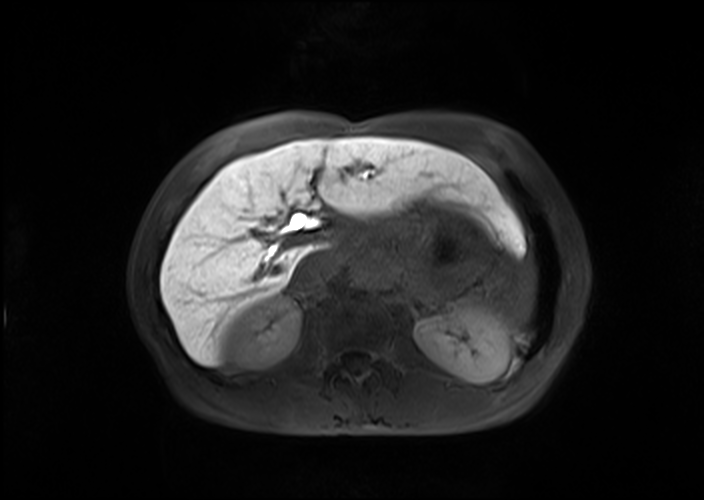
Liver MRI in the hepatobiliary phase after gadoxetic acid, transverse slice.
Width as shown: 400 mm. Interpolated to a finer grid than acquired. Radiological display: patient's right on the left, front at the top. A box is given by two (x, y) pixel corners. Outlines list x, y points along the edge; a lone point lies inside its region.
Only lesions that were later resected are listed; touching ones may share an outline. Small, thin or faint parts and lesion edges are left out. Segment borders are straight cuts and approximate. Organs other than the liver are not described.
Couinaud segment III occupies outline (360, 136) (413, 138) (447, 146) (471, 158) (495, 182) (521, 222) (525, 236) (523, 253) (518, 255) (502, 245) (469, 211) (435, 197) (412, 197) (397, 209) (375, 217) (358, 217) (332, 207) (318, 193) (330, 144) (336, 138). Couinaud segment IV occupies outline (320, 136) (331, 143) (329, 155) (311, 178) (313, 195) (305, 203) (290, 205) (254, 152). Couinaud segment VII occupies outline (168, 248) (301, 263) (277, 291) (231, 312) (217, 336) (217, 361) (213, 365) (204, 365) (182, 345) (162, 293) (160, 272). Couinaud segment VIII is seen at outline (252, 152) (289, 204) (277, 219) (263, 226) (263, 235) (271, 240) (274, 248) (311, 246) (311, 251) (301, 261) (292, 261) (170, 247) (172, 234) (182, 216) (208, 182) (228, 164).
This slice passes through no resected lesion.